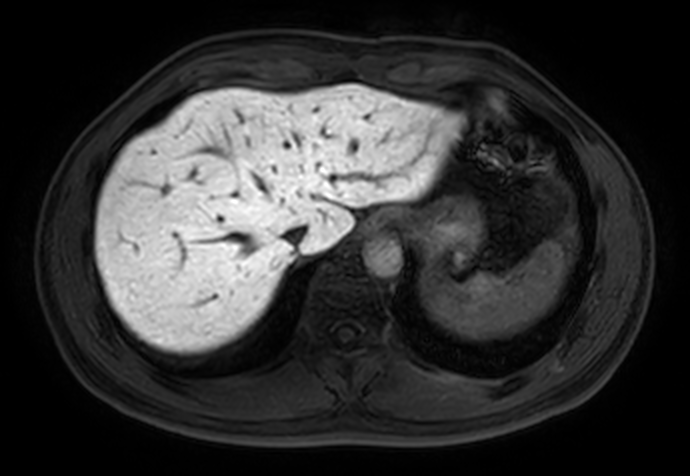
Gd-EOB-DTPA MRI, hepatobiliary phase, before liver resection, transverse slice.
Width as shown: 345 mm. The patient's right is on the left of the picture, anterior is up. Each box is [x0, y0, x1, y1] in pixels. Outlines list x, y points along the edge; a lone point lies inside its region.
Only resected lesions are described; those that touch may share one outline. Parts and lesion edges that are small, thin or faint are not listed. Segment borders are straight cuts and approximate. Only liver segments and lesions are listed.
Segment I (caudate lobe) lies at (326, 223). Segment II (left lateral section, superior) lies at (370, 147). Segment IV (left medial section): (272, 135). Segment VII (right posterior section, superior): (184, 295). Segment VIII (right anterior section, superior): (172, 183).
No lesion that was later resected is cut by this slice.